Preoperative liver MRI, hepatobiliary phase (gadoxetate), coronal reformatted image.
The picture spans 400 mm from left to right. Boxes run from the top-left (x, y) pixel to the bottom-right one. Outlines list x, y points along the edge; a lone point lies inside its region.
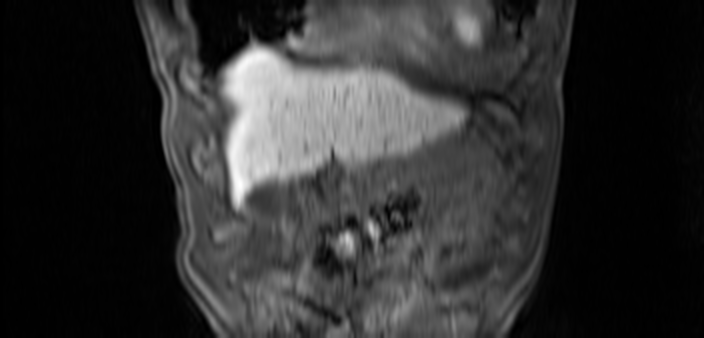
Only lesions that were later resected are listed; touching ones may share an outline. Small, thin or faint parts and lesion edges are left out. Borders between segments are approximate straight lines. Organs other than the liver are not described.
Findings:
- Segment II (left lateral section, superior): (368, 94)
- Segment III (left lateral section, inferior): (358, 145)
- Segment IV (left medial section): (282, 125)
- Segment VIII (right anterior section, superior): (245, 63)
This slice passes through no resected lesion.